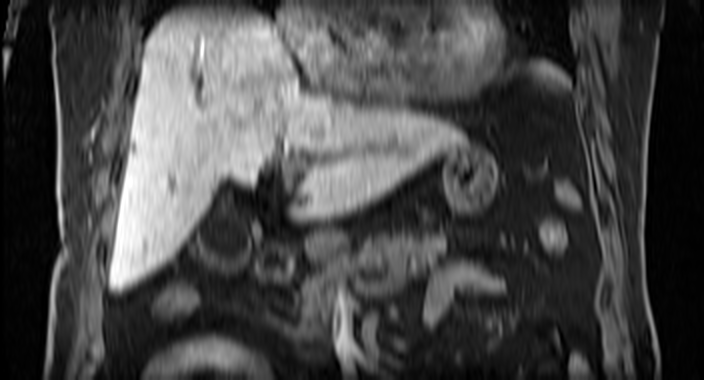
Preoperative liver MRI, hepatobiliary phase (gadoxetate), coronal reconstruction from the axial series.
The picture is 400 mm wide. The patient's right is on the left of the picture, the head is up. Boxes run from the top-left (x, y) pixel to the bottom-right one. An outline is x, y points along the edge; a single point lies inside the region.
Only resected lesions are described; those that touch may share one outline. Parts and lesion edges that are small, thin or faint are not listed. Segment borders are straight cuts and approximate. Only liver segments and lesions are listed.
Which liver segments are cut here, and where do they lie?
Couinaud segment II lies at (357, 150). Couinaud segment III lies at (320, 205). Couinaud segment IV lies at (281, 130). Couinaud segment V is seen at (154, 222). Couinaud segment VIII lies at (208, 62).